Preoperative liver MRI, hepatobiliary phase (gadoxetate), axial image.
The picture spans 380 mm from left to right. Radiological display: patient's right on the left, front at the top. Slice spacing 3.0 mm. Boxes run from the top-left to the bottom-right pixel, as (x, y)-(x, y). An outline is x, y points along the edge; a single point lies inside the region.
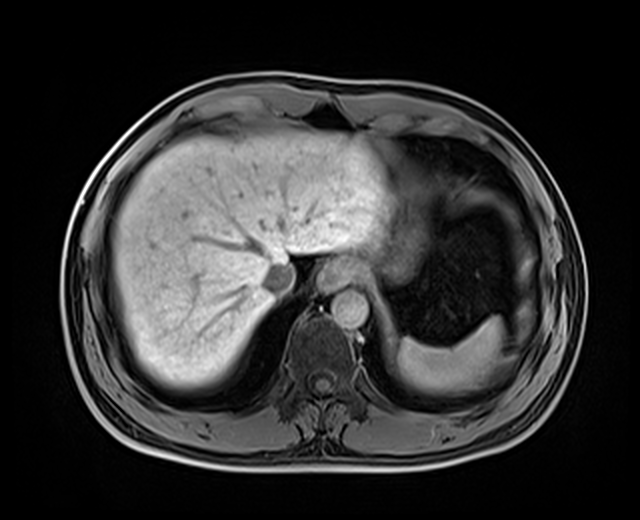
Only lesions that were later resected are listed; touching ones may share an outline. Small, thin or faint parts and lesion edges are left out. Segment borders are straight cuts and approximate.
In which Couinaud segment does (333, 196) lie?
Segment II.
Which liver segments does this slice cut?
Segments II, IV, VII and VIII.